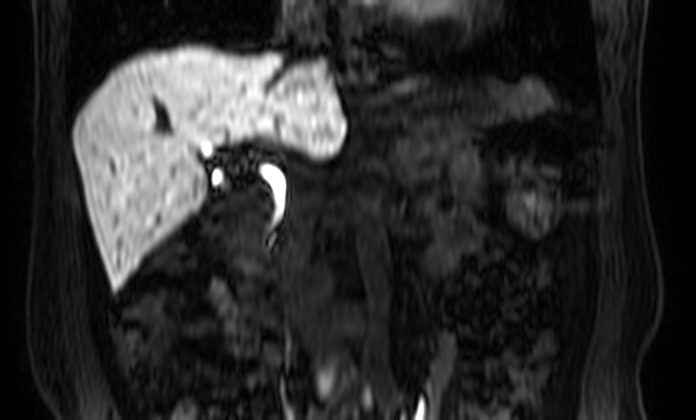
Gadoxetic acid (Gd-EOB-DTPA) enhanced liver MRI, hepatobiliary phase, coronal reconstruction from the axial series.
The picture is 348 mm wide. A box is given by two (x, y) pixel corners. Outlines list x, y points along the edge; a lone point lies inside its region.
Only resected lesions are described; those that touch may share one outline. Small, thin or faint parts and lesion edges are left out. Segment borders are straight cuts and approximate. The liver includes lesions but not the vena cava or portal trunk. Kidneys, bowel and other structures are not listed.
{"liver": "outline (181, 44) (212, 44) (219, 52) (245, 56) (272, 52) (279, 68) (330, 68) (341, 97) (345, 150) (322, 159) (293, 155) (274, 142) (276, 135) (203, 143) (195, 149) (207, 161) (201, 165) (199, 182) (207, 189) (201, 206) (182, 227) (147, 247) (141, 266) (113, 291) (84, 202) (72, 129) (113, 68) (145, 48)"}
No lesion that was later resected is cut by this slice.